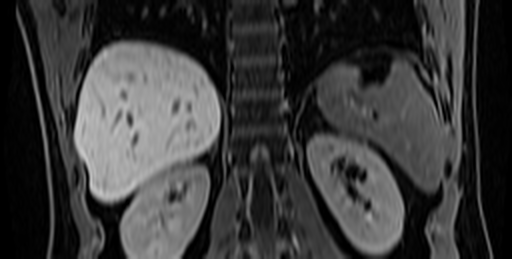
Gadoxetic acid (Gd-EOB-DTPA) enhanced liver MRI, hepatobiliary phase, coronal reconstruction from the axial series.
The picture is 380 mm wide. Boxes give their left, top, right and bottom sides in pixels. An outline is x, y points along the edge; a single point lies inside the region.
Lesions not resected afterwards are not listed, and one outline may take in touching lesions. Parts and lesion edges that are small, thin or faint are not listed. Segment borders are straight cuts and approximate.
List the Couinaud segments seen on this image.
Segments VI and VII.
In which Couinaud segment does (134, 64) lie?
Segment VII.
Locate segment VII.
left=82, top=40, right=213, bottom=88.